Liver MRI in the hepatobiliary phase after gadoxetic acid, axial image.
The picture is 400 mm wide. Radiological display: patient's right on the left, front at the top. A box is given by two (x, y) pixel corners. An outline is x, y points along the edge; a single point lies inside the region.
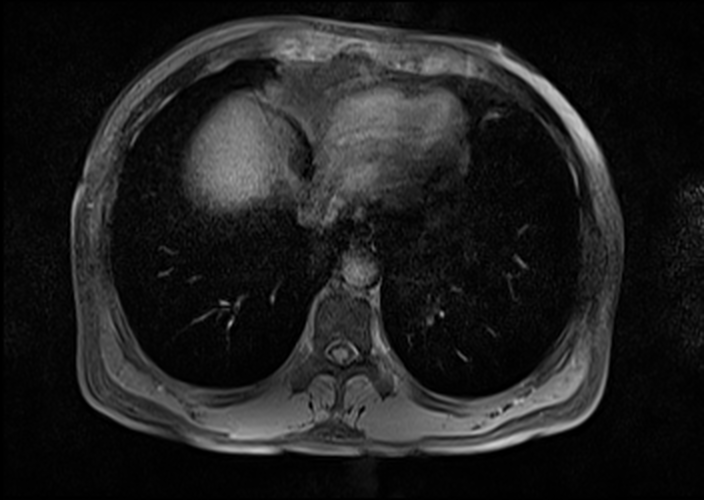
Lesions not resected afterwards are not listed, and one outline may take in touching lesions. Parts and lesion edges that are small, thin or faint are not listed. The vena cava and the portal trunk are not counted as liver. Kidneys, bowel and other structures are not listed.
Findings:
- Liver: outline (232, 100) (243, 100) (257, 112) (275, 148) (279, 165) (275, 171) (265, 174) (267, 185) (261, 195) (235, 205) (220, 205) (196, 189) (192, 177) (192, 152) (198, 136) (210, 125) (214, 114)
No lesion that was later resected is cut by this slice.